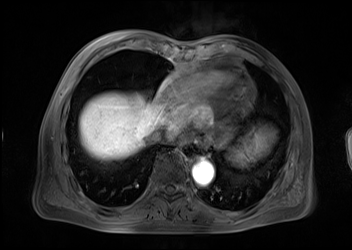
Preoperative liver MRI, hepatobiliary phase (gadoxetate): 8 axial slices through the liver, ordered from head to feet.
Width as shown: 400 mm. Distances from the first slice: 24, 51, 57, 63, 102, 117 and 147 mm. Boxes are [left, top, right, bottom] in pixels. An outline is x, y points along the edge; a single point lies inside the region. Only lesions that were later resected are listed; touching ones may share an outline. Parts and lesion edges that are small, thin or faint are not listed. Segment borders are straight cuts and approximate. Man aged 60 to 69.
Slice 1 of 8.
Shows segments IV, VII and VIII.
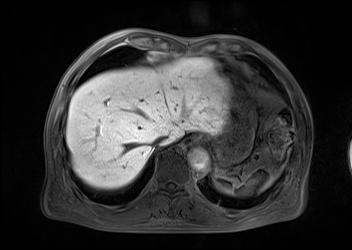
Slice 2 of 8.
Shows segments I, II, IV, VII and VIII.
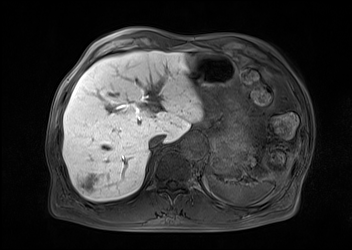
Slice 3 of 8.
Shows segments I, II, IV, VII and VIII. Hepatic lesion at [77, 174, 97, 194], lying in segment VII, measuring 25 mm on this slice, hypointense to the surrounding liver.
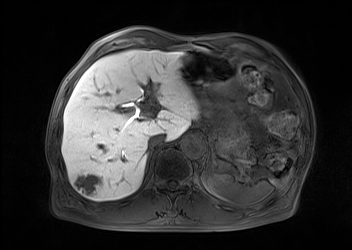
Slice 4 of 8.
Shows segments I, III, IV, V and VI. Hepatic lesion at [75, 175, 102, 195], located in segment VI, 32 mm across on this slice, hypointense relative to the liver.
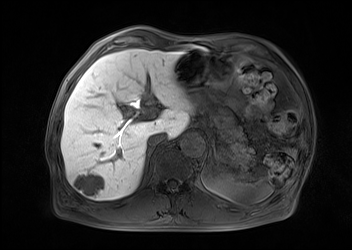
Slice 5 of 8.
Shows segments I, III, IV, V and VI. Hepatic lesion at [73, 172, 105, 196], located in segment VI, measuring 38 mm on this slice, hypointense relative to the liver.
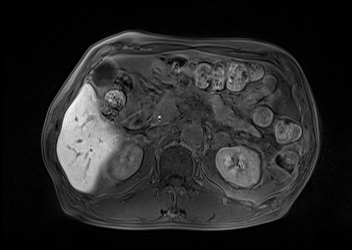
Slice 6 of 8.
Shows segments V and VI.
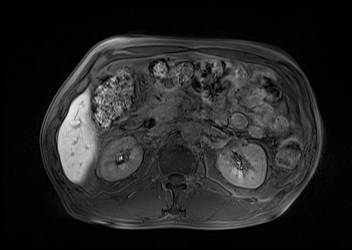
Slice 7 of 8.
Shows segments V and VI.
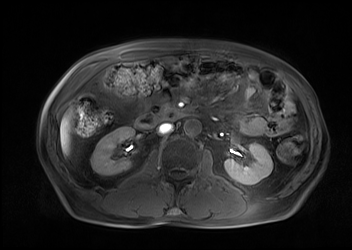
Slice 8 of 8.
Shows the liver.
Overall: hepatic lesion in segment VI, up to 38 mm across; later resected. Histology of the resected specimen: hepatic metastasis.